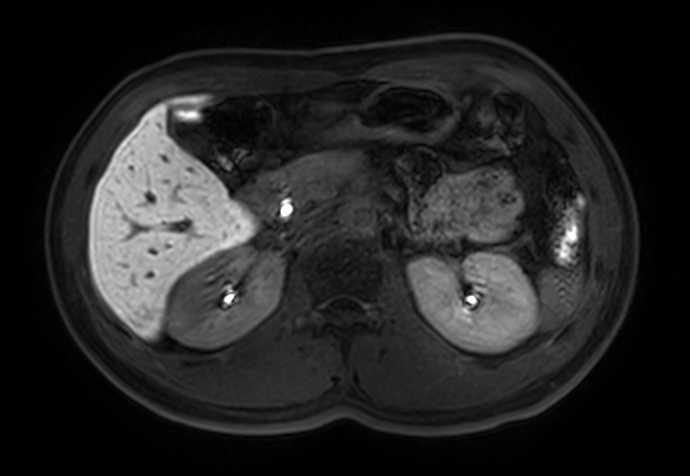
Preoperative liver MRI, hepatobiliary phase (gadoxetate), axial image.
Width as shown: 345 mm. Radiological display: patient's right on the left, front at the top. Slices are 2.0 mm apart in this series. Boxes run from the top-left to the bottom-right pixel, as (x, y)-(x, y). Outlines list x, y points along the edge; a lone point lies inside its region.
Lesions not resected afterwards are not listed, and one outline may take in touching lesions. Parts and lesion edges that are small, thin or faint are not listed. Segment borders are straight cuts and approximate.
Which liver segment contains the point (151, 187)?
S5.
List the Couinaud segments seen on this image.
S5 and S6.
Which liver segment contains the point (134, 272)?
S6.
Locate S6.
Outline (90, 234) (247, 237) (182, 271) (165, 294) (157, 331) (144, 337) (100, 293) (90, 265).